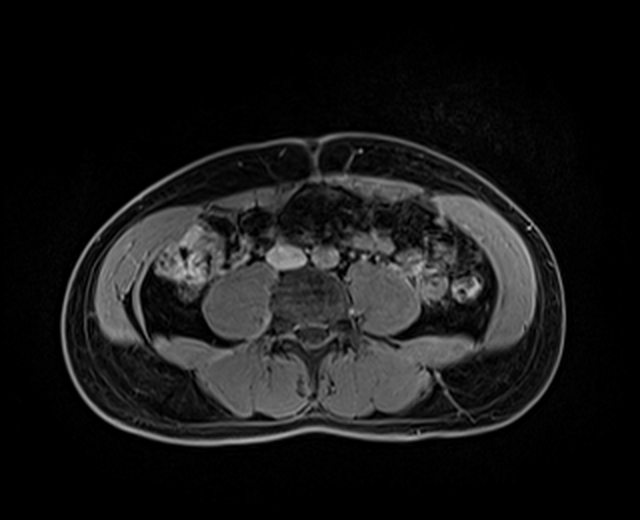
Hepatobiliary-phase MRI of the liver with Gd-EOB-DTPA, axial image.
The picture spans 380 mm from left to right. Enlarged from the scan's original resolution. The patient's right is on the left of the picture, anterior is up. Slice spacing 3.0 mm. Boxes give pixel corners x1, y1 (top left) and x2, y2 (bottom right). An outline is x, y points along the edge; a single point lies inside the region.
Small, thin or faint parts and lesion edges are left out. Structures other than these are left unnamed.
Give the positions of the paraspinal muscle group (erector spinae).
Right paraspinal muscle group (erector spinae): outline 236,354 297,362 301,366 297,384 301,407 293,413 270,413 259,407 244,413 232,407 210,385 206,372. The left paraspinal muscle group (erector spinae) is seen at outline 368,348 389,348 415,362 427,372 425,385 407,405 397,409 372,407 361,413 330,411 320,393 322,372 330,362 343,358 348,350 359,358.